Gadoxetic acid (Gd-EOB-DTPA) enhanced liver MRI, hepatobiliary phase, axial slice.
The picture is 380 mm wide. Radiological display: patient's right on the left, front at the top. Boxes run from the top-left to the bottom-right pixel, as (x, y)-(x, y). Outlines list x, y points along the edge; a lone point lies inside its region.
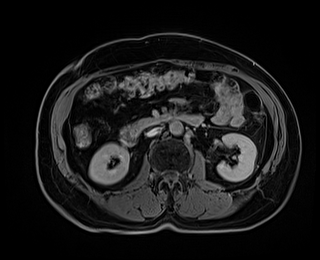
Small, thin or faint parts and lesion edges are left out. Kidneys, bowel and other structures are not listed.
The right paraspinal muscle group lies at (108, 188)-(167, 220). Left paraspinal muscle group: (175, 189)-(231, 218).